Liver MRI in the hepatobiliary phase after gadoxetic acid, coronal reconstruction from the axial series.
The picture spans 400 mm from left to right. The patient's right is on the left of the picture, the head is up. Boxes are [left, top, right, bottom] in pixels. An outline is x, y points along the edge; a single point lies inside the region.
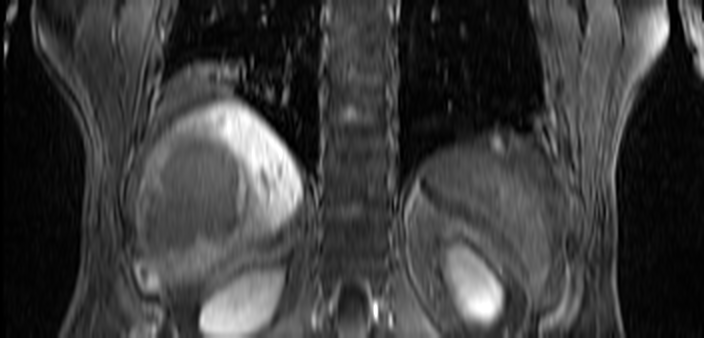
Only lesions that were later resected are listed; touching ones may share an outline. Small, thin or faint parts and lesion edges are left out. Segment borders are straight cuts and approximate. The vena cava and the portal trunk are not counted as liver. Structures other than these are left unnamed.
The liver is seen at [132, 100, 301, 279]. Spleen: outline 449,153 492,153 497,164 533,191 549,244 543,265 546,274 529,279 528,265 498,226 466,205 445,200 424,183 430,165. The liver lesion is seen at [134, 132, 247, 279], located in segments 5, 6 and 7, longest diameter 94 mm here, darker than the surrounding parenchyma.